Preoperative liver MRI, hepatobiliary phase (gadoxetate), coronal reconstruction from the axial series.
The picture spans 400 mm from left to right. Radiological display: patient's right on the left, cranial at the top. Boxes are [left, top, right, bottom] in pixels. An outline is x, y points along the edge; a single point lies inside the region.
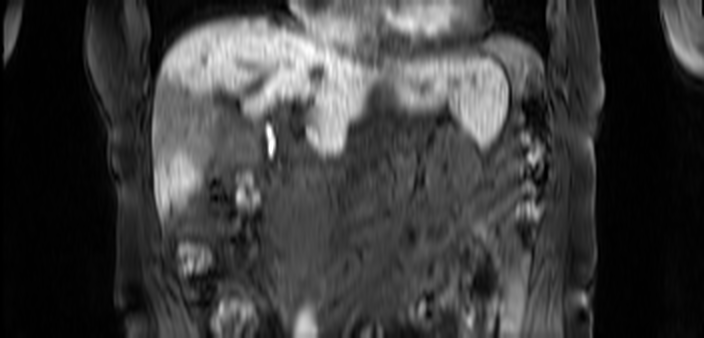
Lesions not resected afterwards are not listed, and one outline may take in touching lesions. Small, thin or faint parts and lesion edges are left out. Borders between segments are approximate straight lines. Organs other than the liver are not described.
Segment I (caudate lobe): [306, 121, 347, 152]. Segment II (left lateral section, superior) is seen at [310, 42, 379, 110] and [386, 58, 507, 110]. Segment III (left lateral section, inferior) occupies outline 309,111 357,111 357,114 347,126 344,120 323,120 320,126 306,126 and box [454, 111, 505, 147]. Segment IV (left medial section) lies at outline 266,22 268,26 276,26 279,32 306,37 313,43 315,54 309,94 277,99 266,115 266,101 260,98. Segment V (right anterior section, inferior) occupies outline 153,126 237,128 236,131 215,133 193,188 178,205 167,205 164,210 160,209 154,188. Segment VIII (right anterior section, superior) lies at [154, 16, 265, 126]. The hepatic lesion occupies [210, 95, 243, 120], in segment VIII, 22 mm across on this slice, hypointense relative to the liver.